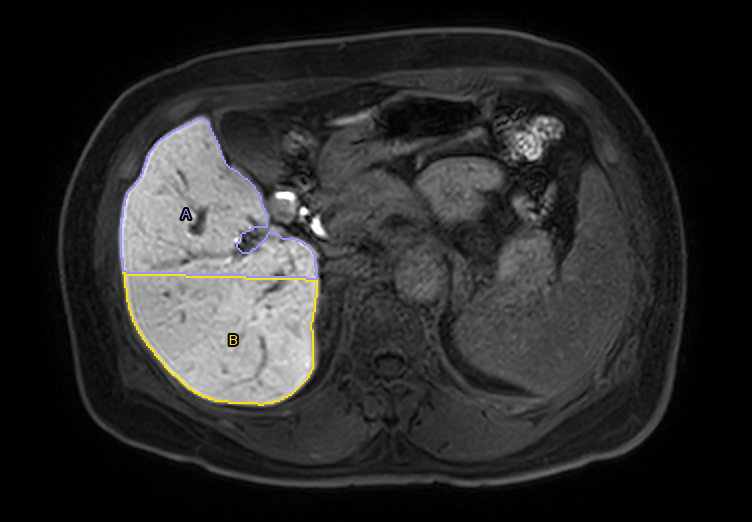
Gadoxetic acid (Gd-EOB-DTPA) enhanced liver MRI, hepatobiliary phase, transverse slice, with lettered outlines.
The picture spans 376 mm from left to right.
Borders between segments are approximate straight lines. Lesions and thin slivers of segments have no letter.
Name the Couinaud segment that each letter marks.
A: segment 5
B: segment 6